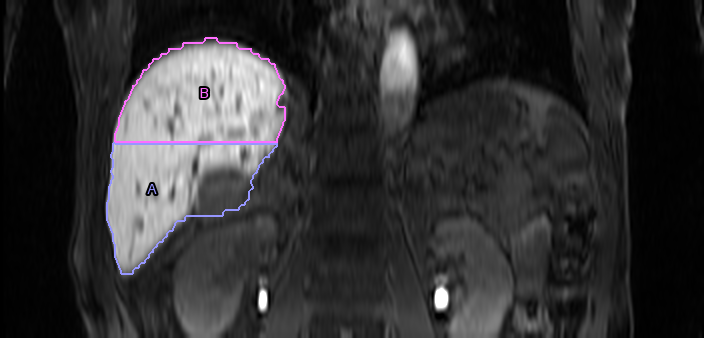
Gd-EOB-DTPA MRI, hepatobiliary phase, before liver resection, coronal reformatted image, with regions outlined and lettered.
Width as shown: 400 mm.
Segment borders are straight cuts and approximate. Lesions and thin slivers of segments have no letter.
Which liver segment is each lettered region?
A: segment VI
B: segment VII